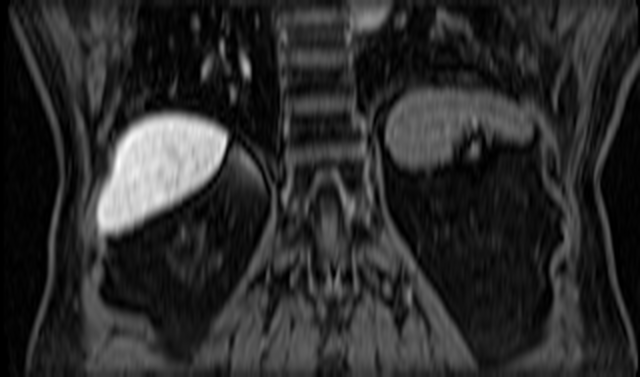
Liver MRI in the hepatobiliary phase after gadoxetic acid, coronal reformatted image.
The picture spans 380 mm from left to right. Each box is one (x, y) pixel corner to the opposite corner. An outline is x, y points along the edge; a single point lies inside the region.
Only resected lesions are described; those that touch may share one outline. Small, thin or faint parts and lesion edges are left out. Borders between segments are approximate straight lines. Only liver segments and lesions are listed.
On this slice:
- Segment VI (right posterior section, inferior): outline 117,153 220,153 223,163 200,193 191,193 178,205 169,205 166,211 155,211 152,217 143,217 124,235 99,235 98,195 112,175
- Segment VII (right posterior section, superior): outline 151,112 192,112 195,118 212,118 215,124 227,131 225,151 118,152 116,142 120,136 127,135 133,124 138,124 141,118 148,118